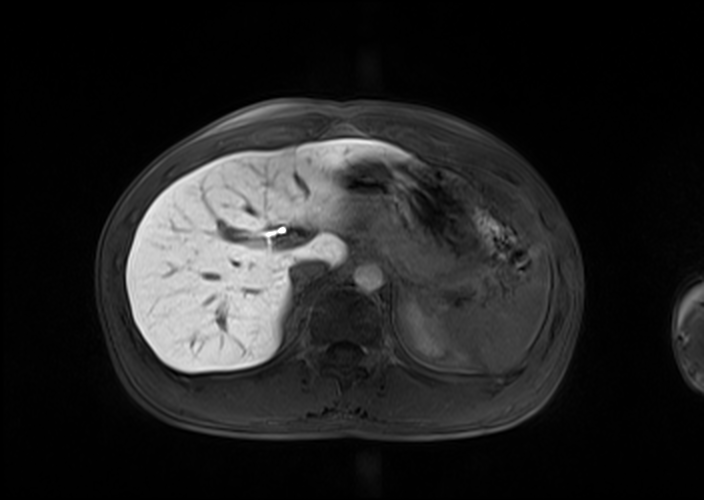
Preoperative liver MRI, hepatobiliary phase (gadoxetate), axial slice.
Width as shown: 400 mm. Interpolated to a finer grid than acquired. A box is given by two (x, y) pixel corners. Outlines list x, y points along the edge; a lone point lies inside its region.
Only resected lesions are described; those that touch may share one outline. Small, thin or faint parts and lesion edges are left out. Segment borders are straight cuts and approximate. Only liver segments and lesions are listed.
Segment I is seen at (326, 247). Segment III: (319, 165). Segment IV lies at (266, 181). Segment VII is seen at (196, 323). Segment VIII lies at (197, 224).
This slice passes through no resected lesion.